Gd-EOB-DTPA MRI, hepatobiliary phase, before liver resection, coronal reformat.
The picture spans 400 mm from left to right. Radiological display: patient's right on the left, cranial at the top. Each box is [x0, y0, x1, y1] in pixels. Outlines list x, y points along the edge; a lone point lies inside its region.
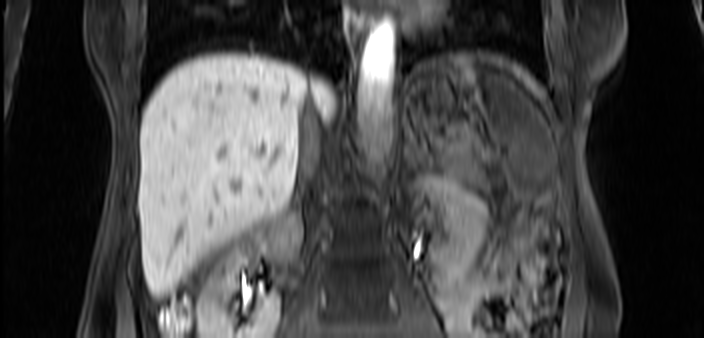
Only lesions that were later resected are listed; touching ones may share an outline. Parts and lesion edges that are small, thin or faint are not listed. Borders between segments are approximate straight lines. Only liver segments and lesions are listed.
S1: outline 313,79 324,79 335,91 337,109 329,120 322,120 322,112 314,104 314,96 310,93. S6 is seen at outline 142,164 297,167 286,205 273,210 266,221 251,226 242,237 225,237 218,247 195,258 193,267 185,270 166,295 153,295 142,257 138,209. S7: outline 207,53 256,53 259,58 278,58 303,75 305,93 299,112 297,163 142,163 146,107 152,104 162,80 173,69 188,63 191,58 204,58.
No lesion that was later resected is cut by this slice.